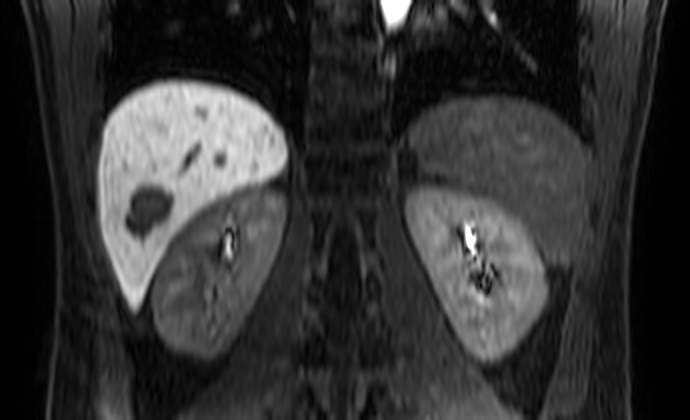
Gd-EOB-DTPA MRI, hepatobiliary phase, before liver resection, coronal reconstruction from the axial series.
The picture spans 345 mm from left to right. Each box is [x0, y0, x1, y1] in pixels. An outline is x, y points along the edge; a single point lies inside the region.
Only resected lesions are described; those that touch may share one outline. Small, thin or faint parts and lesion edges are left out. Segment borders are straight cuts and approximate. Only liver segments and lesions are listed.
S6 is seen at (140, 208). S7: (180, 124). Lesion: [124, 180, 173, 239], lying in S6, 32 mm across on this slice, darker than the surrounding parenchyma.